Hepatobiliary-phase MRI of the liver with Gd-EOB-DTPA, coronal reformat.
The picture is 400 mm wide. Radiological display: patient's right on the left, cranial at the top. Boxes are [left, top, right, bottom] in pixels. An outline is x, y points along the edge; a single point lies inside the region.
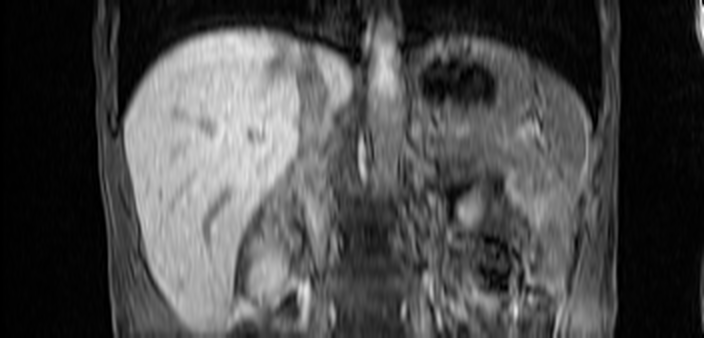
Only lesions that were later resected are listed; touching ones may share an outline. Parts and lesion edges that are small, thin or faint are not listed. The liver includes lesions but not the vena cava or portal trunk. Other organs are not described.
The liver is seen at outline 205,26 264,26 267,32 280,32 279,46 295,48 297,54 299,120 293,157 257,209 247,212 249,220 235,244 233,289 223,318 229,331 198,337 160,294 148,267 124,112 156,54 and outline 318,48 329,48 331,53 342,53 345,61 351,64 349,72 353,75 353,93 350,105 330,104 330,91 322,77 320,64 316,61. Spleen: outline 543,79 556,79 559,85 567,85 577,101 583,133 580,173 567,173 558,157 560,149 552,146 558,133 546,125. The liver lesion lies at outline 177,275 180,275 181,278 185,281 185,283 181,286 181,289 176,289 176,276, longest diameter 9 mm here.